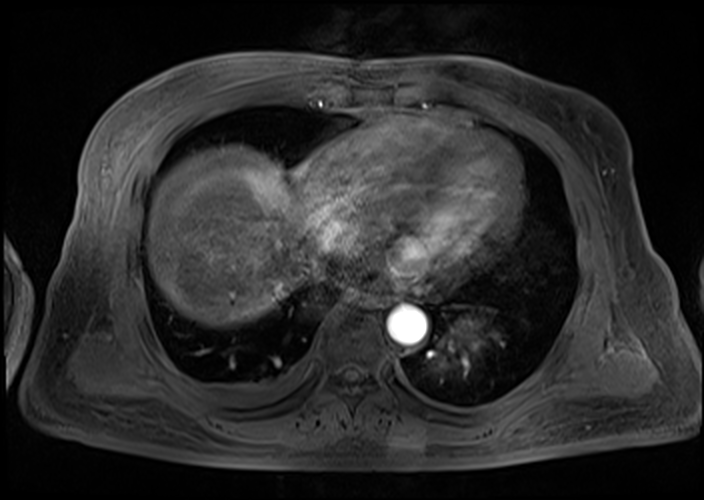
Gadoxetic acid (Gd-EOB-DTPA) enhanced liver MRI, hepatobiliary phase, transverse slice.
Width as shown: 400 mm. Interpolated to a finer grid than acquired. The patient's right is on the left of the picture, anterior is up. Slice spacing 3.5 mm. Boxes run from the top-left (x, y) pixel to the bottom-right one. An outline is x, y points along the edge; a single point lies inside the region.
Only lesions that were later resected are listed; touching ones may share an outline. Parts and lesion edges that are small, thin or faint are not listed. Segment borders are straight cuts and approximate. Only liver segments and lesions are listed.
Located structures:
- Segment VII (right posterior section, superior): outline 216,146 251,148 275,166 295,210 297,237 305,254 305,267 297,287 259,319 235,327 214,327 184,317 166,299 150,265 150,206 164,174 180,158